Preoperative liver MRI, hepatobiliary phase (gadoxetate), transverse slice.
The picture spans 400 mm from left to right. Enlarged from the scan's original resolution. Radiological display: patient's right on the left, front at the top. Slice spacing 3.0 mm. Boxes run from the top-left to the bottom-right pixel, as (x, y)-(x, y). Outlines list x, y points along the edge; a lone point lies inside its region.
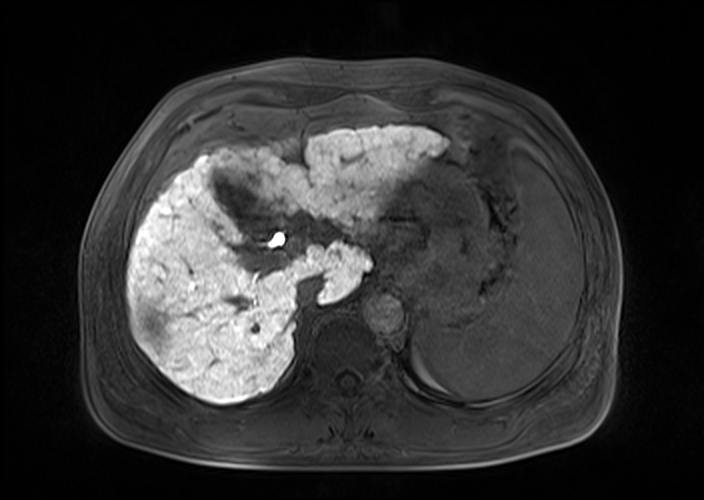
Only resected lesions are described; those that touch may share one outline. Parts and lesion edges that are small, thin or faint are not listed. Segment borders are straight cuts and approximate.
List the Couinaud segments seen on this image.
Segments I, III, IV, V and VI.
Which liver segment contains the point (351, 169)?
Segment III.
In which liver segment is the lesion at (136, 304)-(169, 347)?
Segment VI.
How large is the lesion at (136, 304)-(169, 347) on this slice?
About 26 mm.
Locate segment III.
(302, 122)-(451, 229).
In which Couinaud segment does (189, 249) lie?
Segment V.
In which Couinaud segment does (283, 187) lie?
Segment IV.